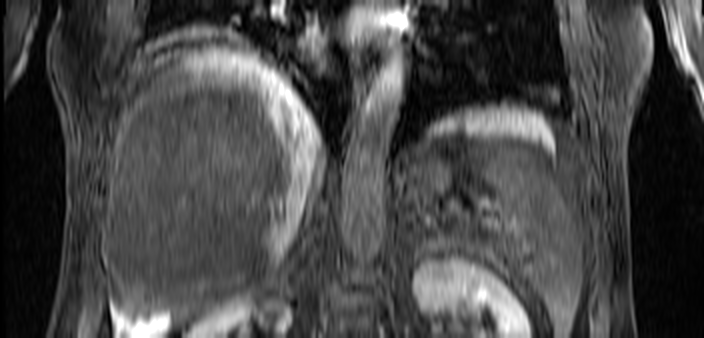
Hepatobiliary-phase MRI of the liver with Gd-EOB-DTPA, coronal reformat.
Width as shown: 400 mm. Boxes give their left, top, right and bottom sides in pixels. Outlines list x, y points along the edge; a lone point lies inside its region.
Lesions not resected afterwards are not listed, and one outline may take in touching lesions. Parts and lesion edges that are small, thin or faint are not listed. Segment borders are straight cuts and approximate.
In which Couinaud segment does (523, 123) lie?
Segment II.
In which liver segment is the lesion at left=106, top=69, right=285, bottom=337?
Segment V with extension into segment VIII.
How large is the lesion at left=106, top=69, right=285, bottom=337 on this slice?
About 164 mm.
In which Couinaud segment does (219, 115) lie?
Segment VIII.
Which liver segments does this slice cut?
Segments II, V, VI, VII and VIII.
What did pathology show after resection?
Hepatocellular carcinoma.